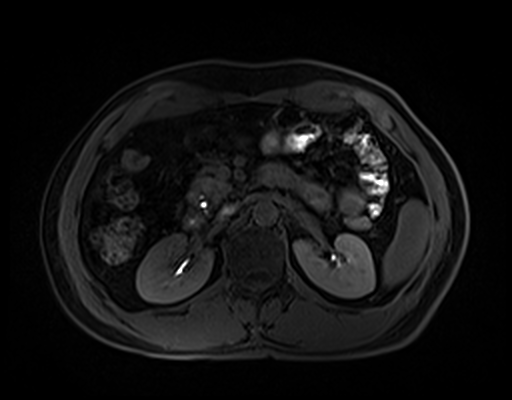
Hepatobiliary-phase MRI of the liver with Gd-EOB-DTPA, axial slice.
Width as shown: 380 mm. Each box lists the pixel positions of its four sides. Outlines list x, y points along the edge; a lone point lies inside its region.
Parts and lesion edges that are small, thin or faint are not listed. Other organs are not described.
The spleen occupies outline (410, 202) (419, 202) (425, 214) (423, 247) (413, 269) (401, 281) (390, 283) (386, 279) (386, 256) (396, 239) (402, 210). Right paraspinal muscle group (erector spinae): outline (216, 300) (245, 300) (245, 303) (255, 310) (255, 321) (251, 325) (245, 324) (245, 337) (225, 345) (194, 347) (162, 341) (144, 331) (134, 321) (134, 318) (174, 314) (187, 316) (192, 310). The left paraspinal muscle group (erector spinae) lies at outline (296, 298) (311, 300) (338, 316) (342, 312) (387, 313) (379, 327) (363, 339) (341, 347) (314, 347) (272, 339) (272, 328) (266, 325) (264, 312) (272, 302) (279, 302) (281, 311) (285, 312).